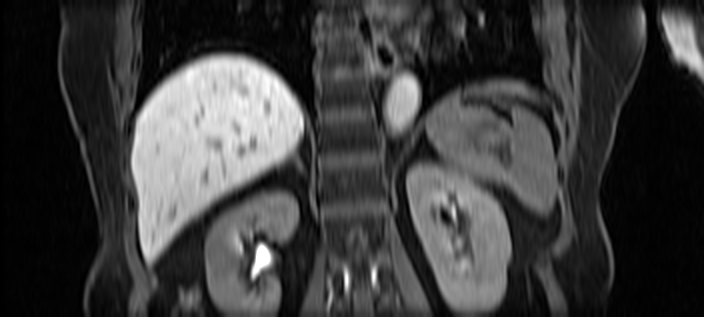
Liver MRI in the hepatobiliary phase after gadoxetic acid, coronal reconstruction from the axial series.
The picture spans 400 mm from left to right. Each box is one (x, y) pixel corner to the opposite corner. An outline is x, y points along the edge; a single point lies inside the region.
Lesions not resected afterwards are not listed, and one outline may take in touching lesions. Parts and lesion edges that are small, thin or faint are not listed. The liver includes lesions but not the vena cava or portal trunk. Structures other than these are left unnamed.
{"liver": "outline 203,58 248,58 250,63 260,63 263,69 276,74 281,83 287,85 297,101 303,125 295,146 280,163 273,163 244,184 227,189 196,216 190,216 149,263 140,241 140,202 132,167 138,117 160,85 173,74 180,74 189,63 201,63", "spleen": "outline 443,95 456,95 461,106 486,106 509,127 514,125 514,101 524,100 525,109 545,122 557,170 546,216 531,210 508,179 469,173 460,163 449,163 430,141 426,117"}
No lesion that was later resected is cut by this slice.